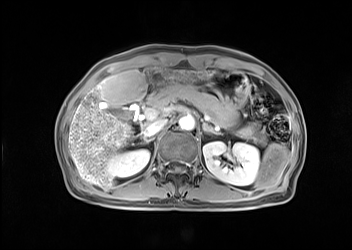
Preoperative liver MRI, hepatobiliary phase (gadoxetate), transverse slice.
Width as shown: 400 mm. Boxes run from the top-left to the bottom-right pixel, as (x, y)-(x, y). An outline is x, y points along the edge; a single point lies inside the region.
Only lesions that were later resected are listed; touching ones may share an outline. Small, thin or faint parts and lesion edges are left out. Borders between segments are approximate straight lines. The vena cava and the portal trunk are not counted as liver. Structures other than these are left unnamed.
The liver lies at outline (145, 66) (216, 71) (210, 78) (148, 86) (144, 97) (139, 101) (112, 105) (99, 100) (96, 106) (121, 121) (121, 126) (131, 138) (132, 144) (106, 159) (110, 188) (85, 180) (69, 148) (71, 123) (79, 105) (86, 94) (107, 77) (130, 69) (138, 69) (143, 73). The spleen lies at (257, 145)-(287, 184). The right back muscle group (paraspinal) lies at (111, 177)-(175, 198). Left back muscle group (paraspinal): (179, 180)-(241, 200). The hepatic lesion is seen at (101, 69)-(146, 104), located in segment IV, 55 mm across on this slice.